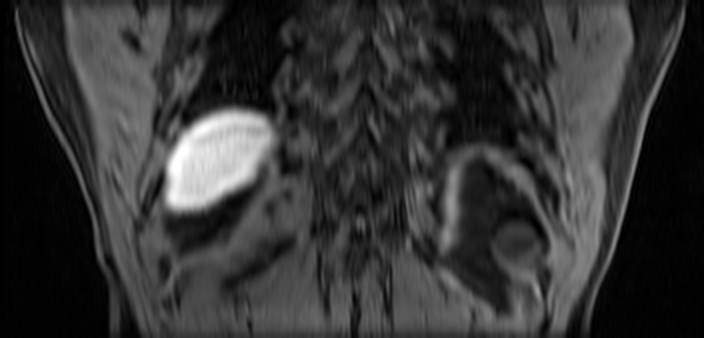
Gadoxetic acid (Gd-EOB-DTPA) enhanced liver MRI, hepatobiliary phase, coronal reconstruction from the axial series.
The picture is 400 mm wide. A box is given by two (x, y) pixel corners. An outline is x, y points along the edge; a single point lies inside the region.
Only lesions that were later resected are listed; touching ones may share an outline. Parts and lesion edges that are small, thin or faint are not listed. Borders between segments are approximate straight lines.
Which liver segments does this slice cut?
S6 and S7.
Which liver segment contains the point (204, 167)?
S6.